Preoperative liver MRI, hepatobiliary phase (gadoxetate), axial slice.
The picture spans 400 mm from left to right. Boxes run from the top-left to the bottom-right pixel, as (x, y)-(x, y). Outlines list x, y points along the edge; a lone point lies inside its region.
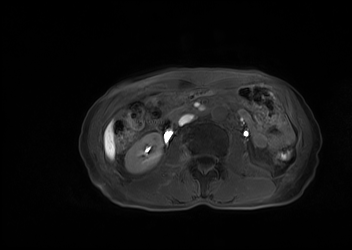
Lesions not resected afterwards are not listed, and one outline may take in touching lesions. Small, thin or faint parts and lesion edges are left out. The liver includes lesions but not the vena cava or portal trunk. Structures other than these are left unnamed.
Liver: (105, 120)-(113, 158). The right paraspinal muscle group lies at (158, 189). The left paraspinal muscle group lies at (231, 189).
No resected lesion lies on this slice.